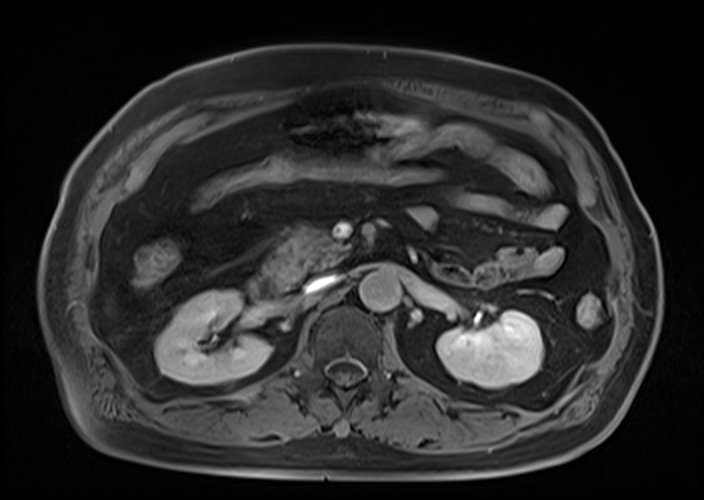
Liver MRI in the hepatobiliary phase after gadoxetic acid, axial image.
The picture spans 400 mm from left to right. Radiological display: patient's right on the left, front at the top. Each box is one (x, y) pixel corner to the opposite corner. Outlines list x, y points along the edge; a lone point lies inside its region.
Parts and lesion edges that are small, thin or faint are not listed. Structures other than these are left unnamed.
Anatomy and findings:
- Right paraspinal muscle group (erector spinae): (162, 394) to (337, 443)
- Left paraspinal muscle group (erector spinae): (350, 398) to (513, 449)